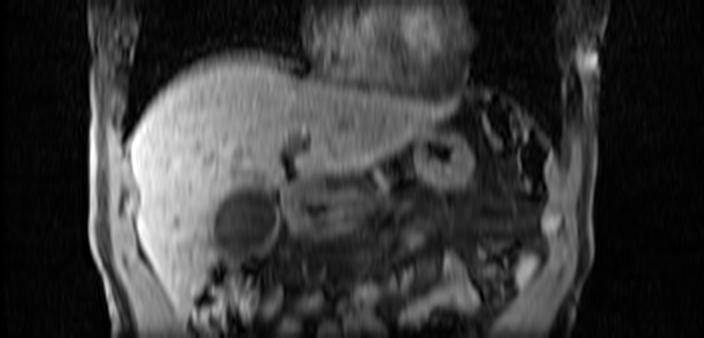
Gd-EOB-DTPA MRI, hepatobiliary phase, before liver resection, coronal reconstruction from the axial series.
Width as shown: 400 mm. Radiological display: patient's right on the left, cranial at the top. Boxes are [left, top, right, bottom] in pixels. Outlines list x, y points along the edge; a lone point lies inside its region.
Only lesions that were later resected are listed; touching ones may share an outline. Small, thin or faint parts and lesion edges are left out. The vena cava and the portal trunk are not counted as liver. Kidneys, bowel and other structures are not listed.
Liver: outline 209,53 278,53 295,59 273,64 288,69 291,79 320,79 345,90 380,90 415,100 452,100 453,109 424,136 413,136 350,173 301,173 296,159 308,151 310,138 284,142 280,184 231,189 213,212 207,236 215,257 182,326 140,241 132,138 156,96.